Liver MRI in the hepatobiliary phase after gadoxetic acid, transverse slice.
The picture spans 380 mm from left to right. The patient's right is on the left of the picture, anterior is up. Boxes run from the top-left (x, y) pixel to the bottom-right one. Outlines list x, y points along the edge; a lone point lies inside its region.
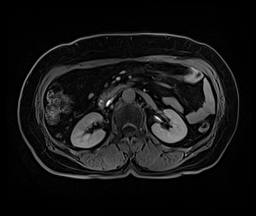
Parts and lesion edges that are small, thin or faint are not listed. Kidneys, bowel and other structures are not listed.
The right paraspinal muscle group is seen at outline 119,144 125,145 127,151 123,155 123,163 114,168 92,168 81,162 79,159 78,156 80,154 95,155 100,150 105,149 111,145 114,145 119,153. The left paraspinal muscle group occupies outline 148,142 161,149 160,157 162,157 164,153 181,152 182,157 167,168 156,169 140,165 135,158 136,154 133,152 132,147 136,143 141,143 141,147 138,150 141,151.